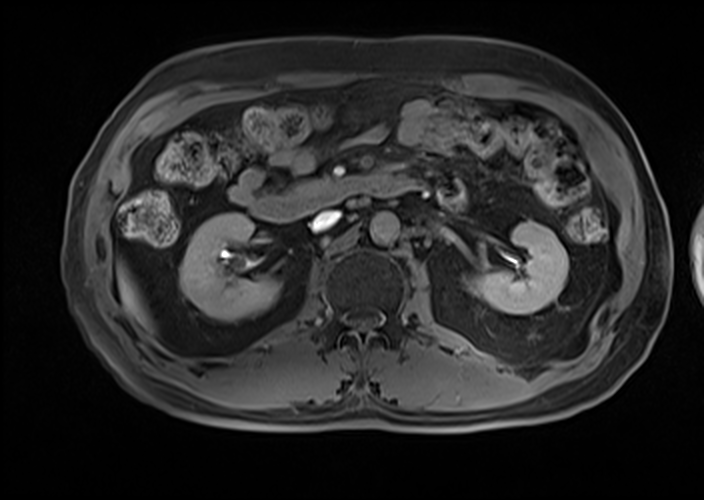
Liver MRI in the hepatobiliary phase after gadoxetic acid, axial slice.
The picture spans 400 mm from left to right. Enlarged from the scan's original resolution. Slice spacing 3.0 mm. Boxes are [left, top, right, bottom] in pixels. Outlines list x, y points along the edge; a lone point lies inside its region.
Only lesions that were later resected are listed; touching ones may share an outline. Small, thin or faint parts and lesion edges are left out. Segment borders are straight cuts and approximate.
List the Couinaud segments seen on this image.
Segment VI.
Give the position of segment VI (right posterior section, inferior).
Outline 118,274 129,274 139,297 143,300 153,320 153,329 146,329 124,307 118,289.